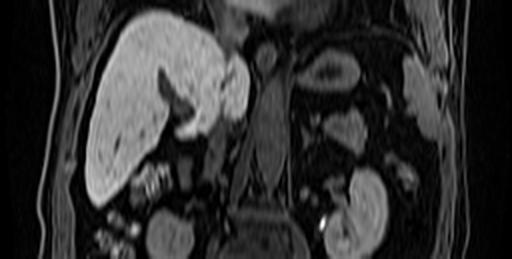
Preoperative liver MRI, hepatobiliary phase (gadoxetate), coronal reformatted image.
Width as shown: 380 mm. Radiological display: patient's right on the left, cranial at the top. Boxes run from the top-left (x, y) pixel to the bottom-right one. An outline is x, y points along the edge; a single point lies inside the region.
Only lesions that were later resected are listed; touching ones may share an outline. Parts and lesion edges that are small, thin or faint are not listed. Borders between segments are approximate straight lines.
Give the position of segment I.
Outline 228,57 241,57 243,61 247,61 249,69 249,95 245,102 247,108 243,116 237,116 235,120 224,120 226,114 218,104 220,89 226,87 222,69 226,67.
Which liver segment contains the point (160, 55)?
Segment VIII.
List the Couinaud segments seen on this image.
Segments I, V and VIII.
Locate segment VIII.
Outline 143,8 178,12 188,24 210,32 227,53 221,65 217,112 194,112 184,96 167,98 168,113 94,112 94,94 108,67 106,61 112,59 134,13.
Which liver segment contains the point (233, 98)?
Segment I.